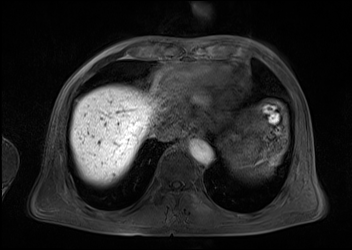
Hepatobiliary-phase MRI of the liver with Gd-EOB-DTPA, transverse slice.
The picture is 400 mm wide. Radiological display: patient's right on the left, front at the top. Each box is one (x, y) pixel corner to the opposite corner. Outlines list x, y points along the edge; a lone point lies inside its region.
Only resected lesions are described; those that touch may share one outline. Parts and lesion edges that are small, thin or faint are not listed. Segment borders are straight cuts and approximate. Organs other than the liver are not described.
Segment 4 lies at (135, 100). Segment 7: (102, 164). Segment 8 is seen at (97, 118).
This slice passes through no resected lesion.